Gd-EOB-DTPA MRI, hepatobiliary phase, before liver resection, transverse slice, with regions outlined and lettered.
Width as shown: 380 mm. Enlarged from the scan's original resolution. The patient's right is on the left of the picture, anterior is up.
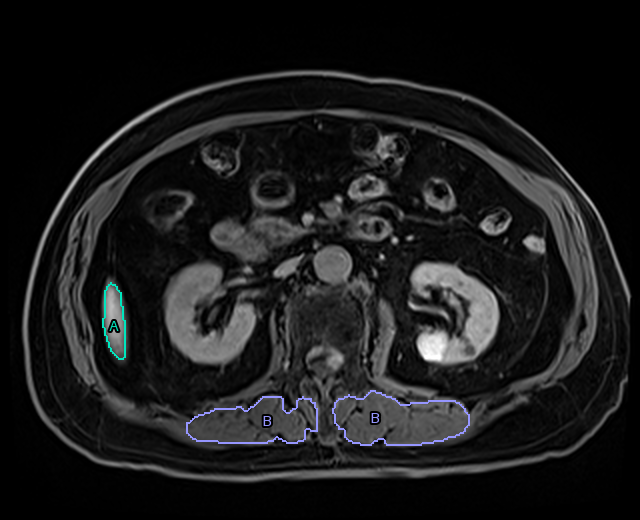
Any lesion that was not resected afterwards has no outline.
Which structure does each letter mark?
A: liver
B: back muscle group (paraspinal)